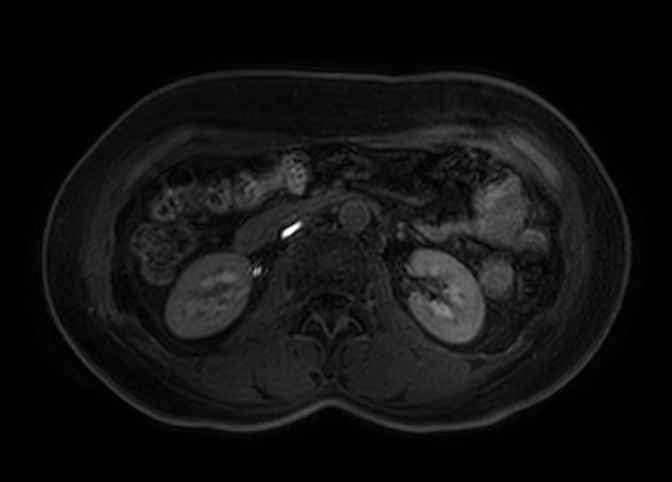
Gd-EOB-DTPA MRI, hepatobiliary phase, before liver resection, transverse slice.
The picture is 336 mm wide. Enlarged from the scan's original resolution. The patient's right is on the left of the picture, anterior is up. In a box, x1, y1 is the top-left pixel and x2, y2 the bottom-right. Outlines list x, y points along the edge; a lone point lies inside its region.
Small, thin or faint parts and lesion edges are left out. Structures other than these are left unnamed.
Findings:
- Right paraspinal muscle group: x1=202 y1=342 x2=319 y2=401
- Left paraspinal muscle group: x1=344 y1=332 x2=469 y2=401